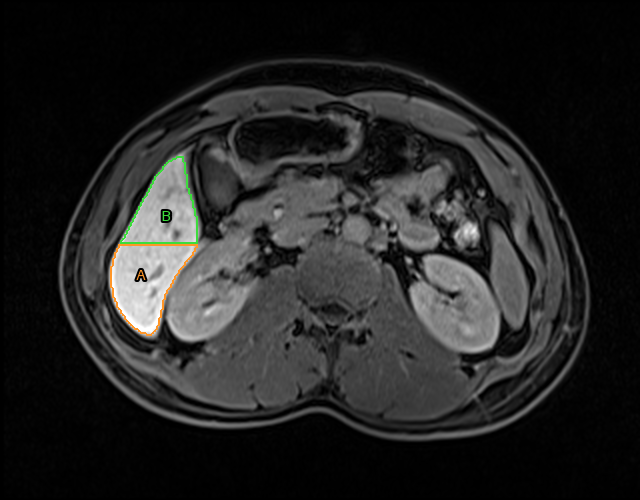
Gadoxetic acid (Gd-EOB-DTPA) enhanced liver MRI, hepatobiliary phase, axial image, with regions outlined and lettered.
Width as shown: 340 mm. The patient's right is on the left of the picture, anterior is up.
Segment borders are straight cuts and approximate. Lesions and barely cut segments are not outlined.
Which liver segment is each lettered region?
A: segment VI (right posterior section, inferior)
B: segment V (right anterior section, inferior)